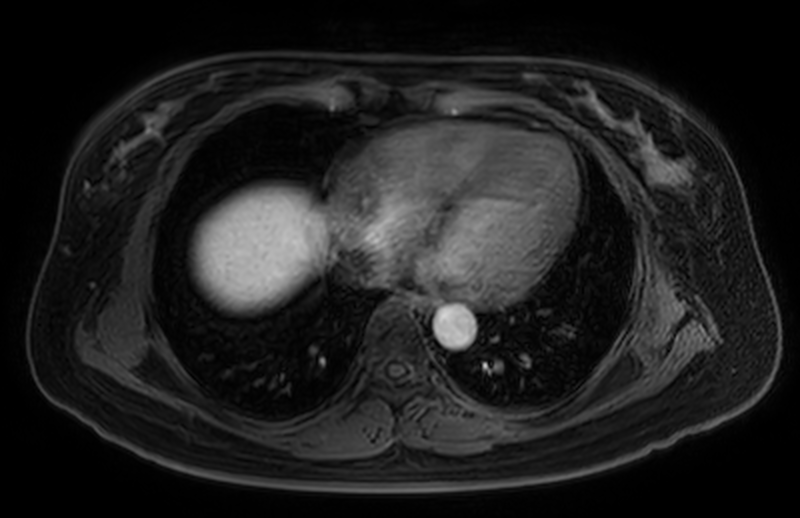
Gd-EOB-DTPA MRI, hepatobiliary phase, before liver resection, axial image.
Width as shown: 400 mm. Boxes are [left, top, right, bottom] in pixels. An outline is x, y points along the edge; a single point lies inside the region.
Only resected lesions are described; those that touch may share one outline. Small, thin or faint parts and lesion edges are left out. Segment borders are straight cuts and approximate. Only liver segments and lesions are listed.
Segment IV: outline 262,188 285,188 301,194 319,214 323,245 316,249 230,205 236,198. Segment VIII: outline 226,206 317,250 307,273 281,297 253,307 232,307 214,297 204,285 196,267 198,232 210,216.